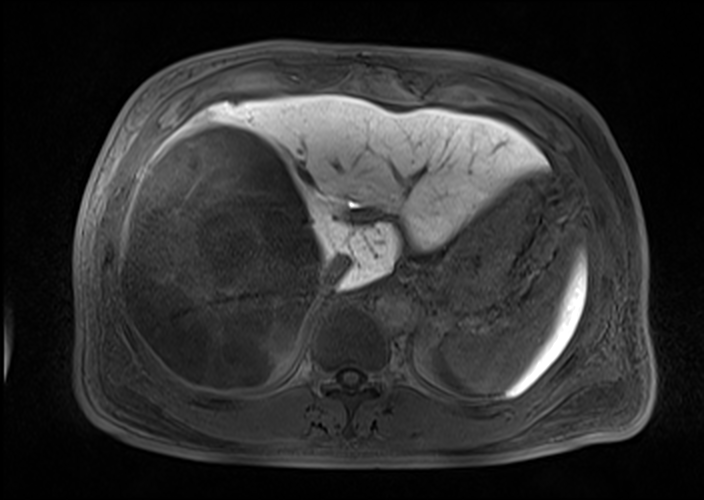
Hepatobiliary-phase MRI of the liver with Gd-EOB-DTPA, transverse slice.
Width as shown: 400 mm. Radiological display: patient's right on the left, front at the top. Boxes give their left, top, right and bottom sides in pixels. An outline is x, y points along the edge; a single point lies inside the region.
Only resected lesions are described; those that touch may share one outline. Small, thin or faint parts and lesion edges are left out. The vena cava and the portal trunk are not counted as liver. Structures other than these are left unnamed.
Liver: outline (318, 94) (363, 98) (386, 112) (443, 108) (495, 118) (527, 136) (549, 169) (522, 173) (447, 245) (431, 251) (414, 249) (402, 220) (383, 203) (346, 207) (344, 226) (393, 224) (401, 238) (393, 271) (336, 291) (354, 265) (336, 251) (281, 383) (245, 395) (186, 387) (150, 357) (122, 311) (118, 248) (134, 186) (160, 144) (200, 108) and outline (584, 248) (587, 248) (587, 295) (577, 331) (557, 361) (531, 387) (515, 399) (504, 399) (506, 388) (524, 371) (540, 344) (550, 335) (556, 310) (566, 293) (566, 278). The spleen is seen at outline (546, 284) (555, 284) (561, 297) (555, 302) (549, 329) (521, 377) (495, 389) (480, 389) (452, 371) (446, 361) (448, 340) (458, 334) (497, 338) (509, 332) (524, 319) (534, 296). The hepatic lesion lies at outline (210, 124) (257, 132) (287, 156) (305, 190) (327, 254) (323, 289) (305, 316) (289, 373) (275, 387) (245, 395) (218, 395) (190, 387) (160, 367) (146, 351) (118, 289) (120, 254) (130, 229) (128, 214) (144, 176) (176, 140), longest diameter 156 mm here, hypointense relative to the liver.